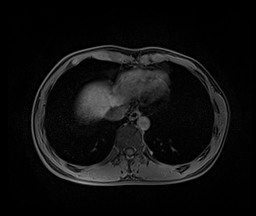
Hepatobiliary-phase MRI of the liver with Gd-EOB-DTPA: 9 axial slices through the liver, ordered from head to feet.
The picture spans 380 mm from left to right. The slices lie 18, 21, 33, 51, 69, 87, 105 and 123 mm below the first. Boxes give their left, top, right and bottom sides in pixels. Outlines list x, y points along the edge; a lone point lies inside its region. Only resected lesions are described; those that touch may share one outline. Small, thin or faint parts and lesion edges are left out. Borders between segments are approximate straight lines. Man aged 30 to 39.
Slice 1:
Seen here: Couinaud segments IV and VIII.
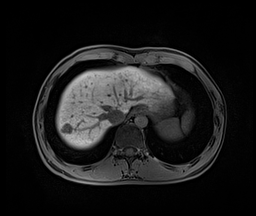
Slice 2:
Seen here: Couinaud segments I, II, IV, VII and VIII. Liver lesion at left=61, top=123, right=71, bottom=133, lying in Couinaud segment VII, 18 mm across on this slice, darker than the surrounding parenchyma.
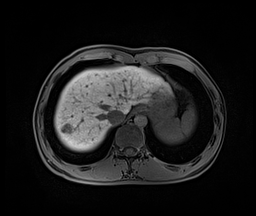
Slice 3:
Seen here: Couinaud segments I, II, IV, VII and VIII. Liver lesion at left=61, top=123, right=73, bottom=133, located in Couinaud segment VII, 21 mm across on this slice, hypointense to the surrounding liver.
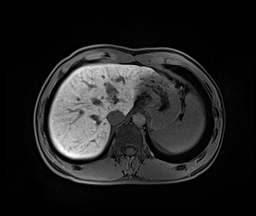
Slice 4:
Seen here: Couinaud segments I, II, IV, VII and VIII.
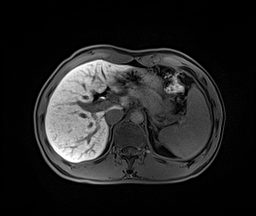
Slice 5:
Seen here: Couinaud segments I, III, IV, V and VI.
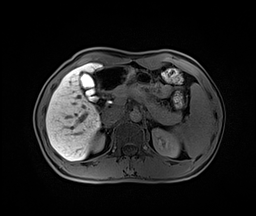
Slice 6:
Seen here: Couinaud segments IV, V and VI.
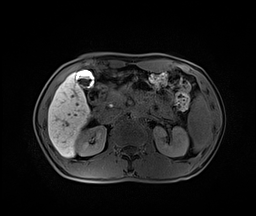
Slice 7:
Seen here: Couinaud segments V and VI.
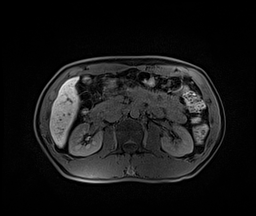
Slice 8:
Seen here: Couinaud segments V and VI.
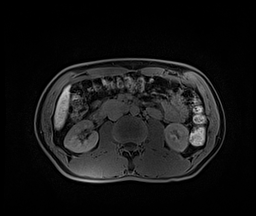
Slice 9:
Seen here: the liver.
Impression: liver lesion in Couinaud segment VII, up to 21 mm across; later resected. Histology of the resected specimen: hepatocellular carcinoma. Pathology of the surrounding liver: fibrosis or cirrhosis.